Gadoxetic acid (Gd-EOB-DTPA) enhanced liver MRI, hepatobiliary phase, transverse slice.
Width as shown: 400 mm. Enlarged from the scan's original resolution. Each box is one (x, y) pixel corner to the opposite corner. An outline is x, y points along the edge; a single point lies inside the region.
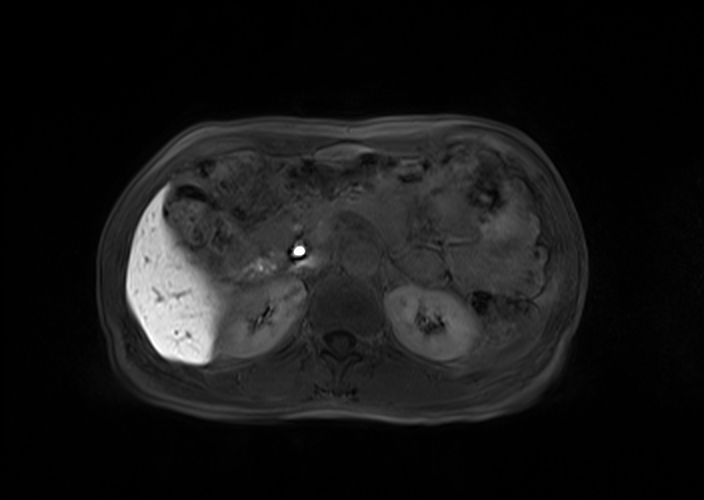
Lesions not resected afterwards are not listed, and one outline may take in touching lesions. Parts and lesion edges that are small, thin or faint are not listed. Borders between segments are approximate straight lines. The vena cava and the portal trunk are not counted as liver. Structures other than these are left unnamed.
The liver is seen at (126, 194) to (213, 363). The right paraspinal muscle group (erector spinae) is seen at (273, 381). Left paraspinal muscle group (erector spinae): (391, 380).
This slice passes through no resected lesion.